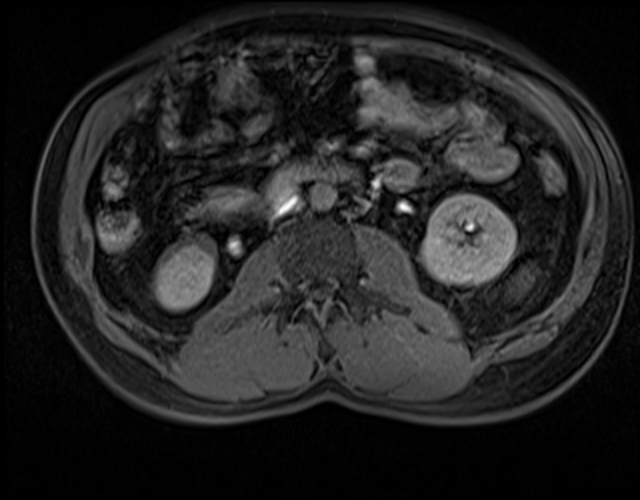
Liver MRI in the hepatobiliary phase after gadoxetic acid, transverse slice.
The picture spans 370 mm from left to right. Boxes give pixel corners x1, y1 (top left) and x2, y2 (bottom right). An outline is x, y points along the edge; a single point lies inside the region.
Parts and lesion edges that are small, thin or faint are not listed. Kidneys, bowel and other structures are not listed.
The right back muscle group (paraspinal) is seen at x1=176 y1=316 x2=315 y2=399. The left back muscle group (paraspinal) lies at x1=332 y1=316 x2=471 y2=399.